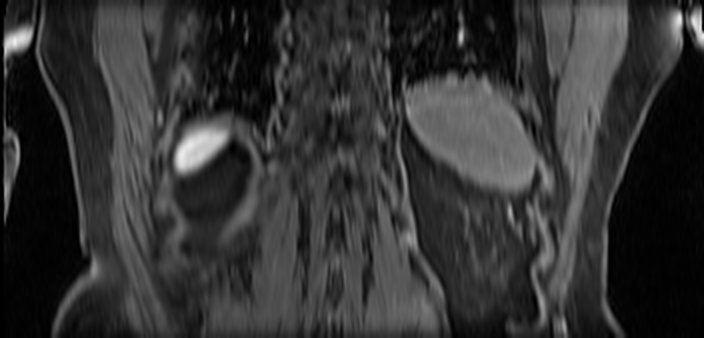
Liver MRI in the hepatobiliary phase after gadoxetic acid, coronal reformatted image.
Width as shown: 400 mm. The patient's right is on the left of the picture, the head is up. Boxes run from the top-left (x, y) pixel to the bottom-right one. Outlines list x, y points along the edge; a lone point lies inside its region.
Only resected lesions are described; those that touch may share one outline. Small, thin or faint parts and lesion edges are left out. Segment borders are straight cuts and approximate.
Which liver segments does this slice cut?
Segments VI and VII.
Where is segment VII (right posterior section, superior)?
Outline 207,127 218,127 225,133 215,152 176,152 178,143 184,143 189,132 204,132.
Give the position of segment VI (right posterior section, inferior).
Outline 175,153 215,153 215,157 209,157 194,173 179,173 174,167.